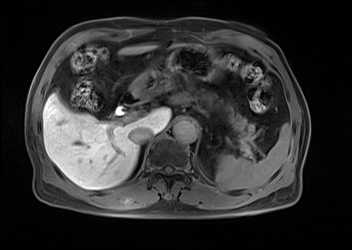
Liver MRI in the hepatobiliary phase after gadoxetic acid, axial slice.
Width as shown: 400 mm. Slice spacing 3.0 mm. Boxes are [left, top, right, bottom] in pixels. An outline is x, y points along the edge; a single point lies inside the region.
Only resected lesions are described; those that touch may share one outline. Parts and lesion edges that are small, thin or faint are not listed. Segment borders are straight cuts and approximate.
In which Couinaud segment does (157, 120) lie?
Segment I.
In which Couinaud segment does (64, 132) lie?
Segment V.
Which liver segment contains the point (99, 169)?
Segment VI.
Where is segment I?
Outline 159,107 167,107 171,110 170,118 161,131 154,133 150,129 144,127 133,128 132,124 134,122 148,114 153,109.
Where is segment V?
Outline 52,93 56,93 61,103 72,113 90,115 99,121 112,123 121,127 131,124 133,129 129,133 128,139 132,143 61,154 49,154 43,140 43,110 46,101.
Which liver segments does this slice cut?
Segments I, III, V and VI.